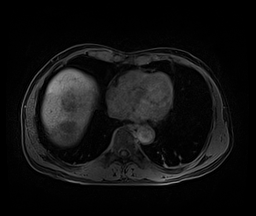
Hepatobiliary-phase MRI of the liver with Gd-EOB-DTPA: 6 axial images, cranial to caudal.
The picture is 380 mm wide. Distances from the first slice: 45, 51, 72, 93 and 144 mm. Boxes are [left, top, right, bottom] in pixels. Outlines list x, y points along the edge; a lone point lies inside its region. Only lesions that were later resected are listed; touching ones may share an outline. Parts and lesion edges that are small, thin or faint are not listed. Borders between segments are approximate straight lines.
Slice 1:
Seen here: Couinaud segments VII and VIII. Hepatic lesion at [51, 121, 80, 145] and [62, 88, 94, 118], lying in Couinaud segments VII and VIII, longest diameter 54 mm here (largest piece), hypointense relative to the liver.
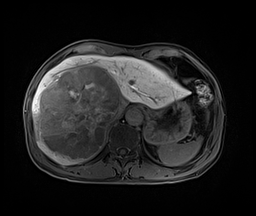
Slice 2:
Seen here: the liver. Hepatic lesion at [40, 64, 120, 161], longest diameter 150 mm here, darker than the surrounding parenchyma.
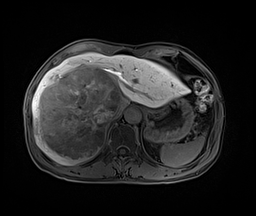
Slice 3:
Seen here: the liver. Hepatic lesion at [40, 65, 121, 160], longest diameter 146 mm here, darker than the surrounding parenchyma.
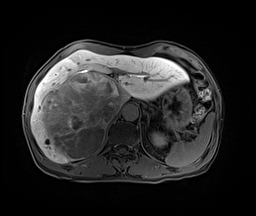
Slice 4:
Seen here: the liver. Hepatic lesion at [46, 72, 120, 159], longest diameter 138 mm here, hypointense relative to the liver.
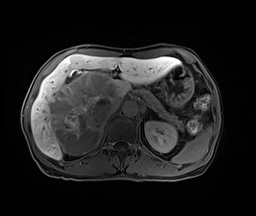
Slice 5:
Seen here: the liver. Hepatic lesion at [49, 72, 117, 155], measuring 132 mm on this slice, hypointense to the surrounding liver.
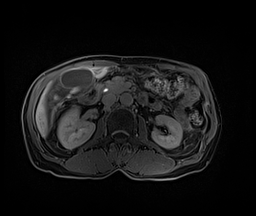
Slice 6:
Seen here: the liver.
Impression: hepatic lesion, up to 150 mm across; later resected.